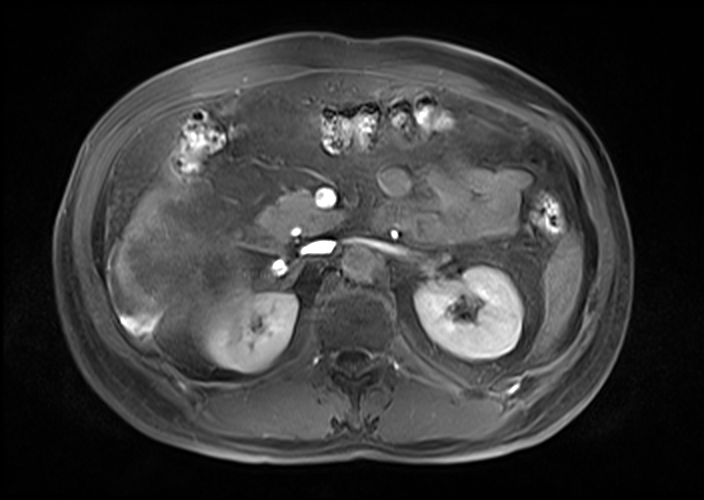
Gadoxetic acid (Gd-EOB-DTPA) enhanced liver MRI, hepatobiliary phase, transverse slice.
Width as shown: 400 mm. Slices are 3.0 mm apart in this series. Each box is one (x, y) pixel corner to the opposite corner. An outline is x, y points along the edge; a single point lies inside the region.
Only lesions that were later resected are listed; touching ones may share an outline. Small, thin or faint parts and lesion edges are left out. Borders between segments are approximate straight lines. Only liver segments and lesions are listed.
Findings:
- Segment V: (181, 250)